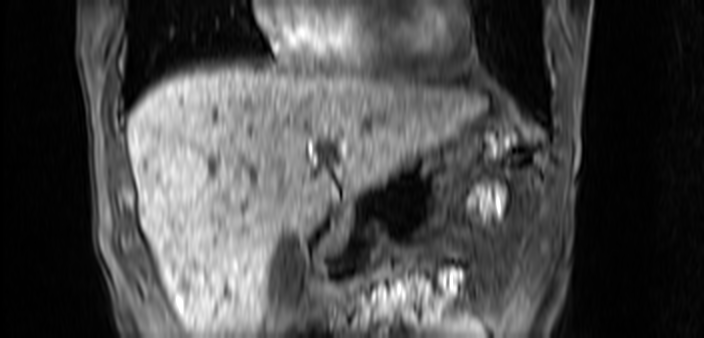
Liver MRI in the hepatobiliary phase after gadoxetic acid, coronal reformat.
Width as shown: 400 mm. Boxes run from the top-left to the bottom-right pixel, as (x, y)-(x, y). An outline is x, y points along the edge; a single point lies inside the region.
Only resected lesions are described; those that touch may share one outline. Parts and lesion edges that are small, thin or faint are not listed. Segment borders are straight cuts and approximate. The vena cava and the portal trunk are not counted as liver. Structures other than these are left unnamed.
Liver: (128, 69)-(487, 337).
This slice passes through no resected lesion.